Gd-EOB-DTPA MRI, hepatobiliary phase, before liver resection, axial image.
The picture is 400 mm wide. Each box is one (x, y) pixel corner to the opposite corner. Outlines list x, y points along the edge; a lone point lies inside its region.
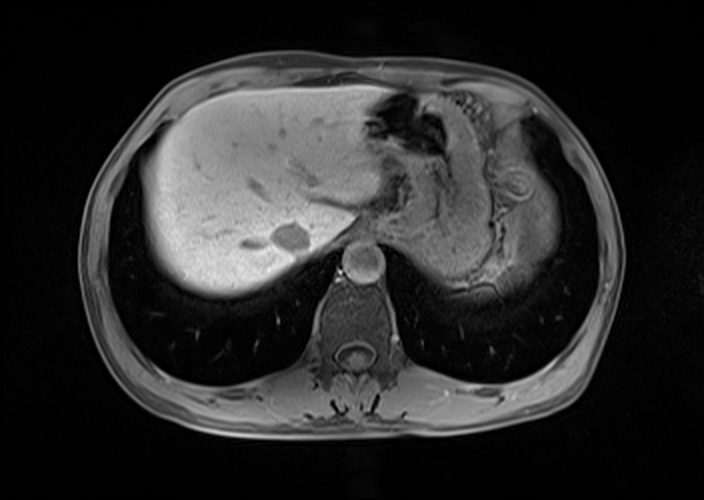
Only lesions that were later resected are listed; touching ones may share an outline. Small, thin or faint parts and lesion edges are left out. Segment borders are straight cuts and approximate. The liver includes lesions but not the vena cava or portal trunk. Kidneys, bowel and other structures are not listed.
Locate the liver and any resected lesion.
The liver occupies outline 346,84 385,88 383,97 367,106 361,132 381,172 381,187 361,203 315,195 311,201 355,214 353,223 321,249 310,249 301,225 272,231 269,237 295,259 243,291 210,293 182,279 162,259 150,231 146,191 148,166 176,120 196,104 228,92.
This slice passes through no resected lesion.